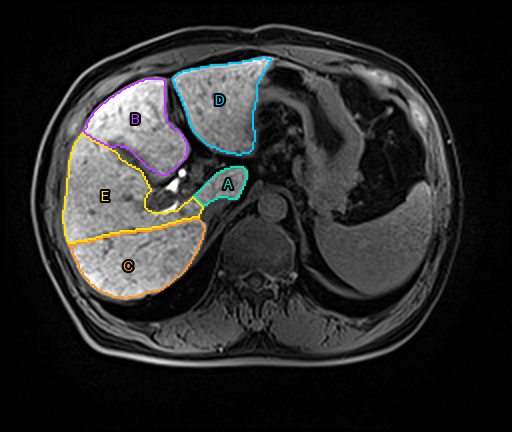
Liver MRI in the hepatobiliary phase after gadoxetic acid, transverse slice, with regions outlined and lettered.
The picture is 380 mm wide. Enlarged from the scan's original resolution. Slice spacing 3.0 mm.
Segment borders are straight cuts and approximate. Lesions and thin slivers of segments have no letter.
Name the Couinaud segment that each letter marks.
A: Couinaud segment I
B: Couinaud segment IV
C: Couinaud segment VI
D: Couinaud segment III
E: Couinaud segment V